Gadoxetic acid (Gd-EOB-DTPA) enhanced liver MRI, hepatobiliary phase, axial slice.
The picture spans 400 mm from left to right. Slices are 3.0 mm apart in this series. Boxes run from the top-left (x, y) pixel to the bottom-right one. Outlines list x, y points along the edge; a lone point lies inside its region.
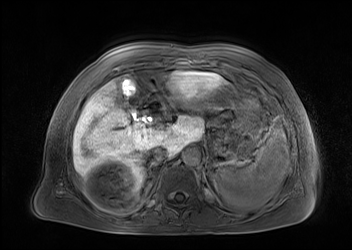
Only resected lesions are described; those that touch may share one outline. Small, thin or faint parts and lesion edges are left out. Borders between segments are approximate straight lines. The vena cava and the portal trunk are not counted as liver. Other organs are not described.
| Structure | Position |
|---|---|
| liver | outline 111,81 114,84 114,89 110,92 114,96 113,102 126,114 131,124 160,130 171,125 181,114 199,116 204,121 202,137 170,156 163,144 146,148 147,150 141,154 145,180 139,198 123,211 99,207 84,192 83,177 73,165 73,139 78,118 96,92 and box (166, 69) to (225, 110) |
| spleen | outline 276,127 279,127 284,134 285,160 280,177 272,186 271,192 262,201 252,206 234,204 218,181 219,174 226,169 246,169 255,165 |
| lesion | (83, 161) to (137, 211); located in Couinaud segment VI; 64 mm across on this slice; hypointense relative to the liver |